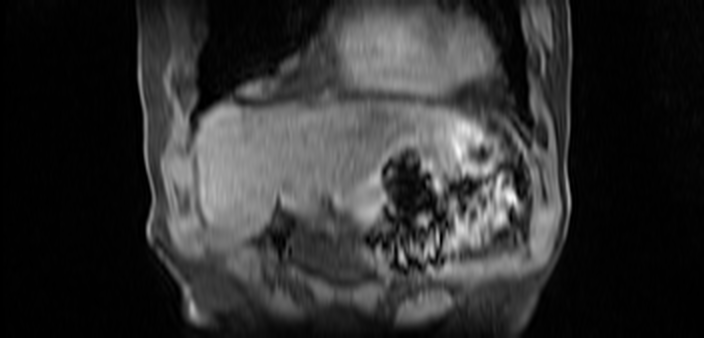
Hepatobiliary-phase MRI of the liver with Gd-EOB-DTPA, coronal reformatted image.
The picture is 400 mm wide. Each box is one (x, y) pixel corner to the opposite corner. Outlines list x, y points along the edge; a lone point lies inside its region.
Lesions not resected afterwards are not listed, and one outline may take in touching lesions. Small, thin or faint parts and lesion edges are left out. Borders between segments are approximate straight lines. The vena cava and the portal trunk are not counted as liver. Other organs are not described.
On this slice:
- Liver: outline 375,100 444,106 471,125 435,136 424,147 397,147 362,179 325,189 314,210 291,210 277,194 263,230 250,237 225,237 214,230 196,180 202,122 219,106 318,111 321,106 372,106
No resected lesion lies on this slice.